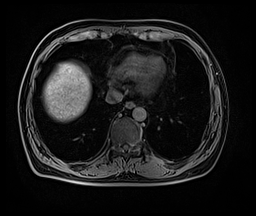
Liver MRI in the hepatobiliary phase after gadoxetic acid, transverse slice.
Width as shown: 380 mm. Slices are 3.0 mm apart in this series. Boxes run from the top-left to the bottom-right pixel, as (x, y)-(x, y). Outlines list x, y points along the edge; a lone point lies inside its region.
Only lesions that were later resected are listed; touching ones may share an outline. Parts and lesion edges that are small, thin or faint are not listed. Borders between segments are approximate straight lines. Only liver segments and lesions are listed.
{"segment 4": "outline (62, 63) (70, 63) (78, 66) (85, 74) (89, 82) (89, 89) (70, 82) (64, 78) (54, 74) (58, 66)", "segment 7": "outline (78, 113) (80, 113) (78, 114) (76, 116) (69, 119) (68, 120) (61, 120) (58, 118) (60, 118) (61, 117) (64, 117) (65, 116) (68, 116) (69, 115) (72, 115) (73, 114) (77, 114)", "segment 8": "outline (53, 74) (70, 83) (89, 90) (89, 97) (81, 112) (60, 117) (55, 117) (48, 111) (44, 99) (44, 89) (46, 83)"}
No lesion that was later resected is cut by this slice.